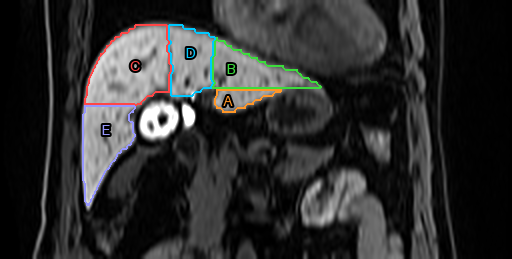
Preoperative liver MRI, hepatobiliary phase (gadoxetate), coronal reformatted image, with lettered outlines.
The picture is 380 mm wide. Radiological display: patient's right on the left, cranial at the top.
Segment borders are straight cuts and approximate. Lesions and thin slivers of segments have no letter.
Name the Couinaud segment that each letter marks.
A: segment III
B: segment II
C: segment VIII
D: segment IV
E: segment V